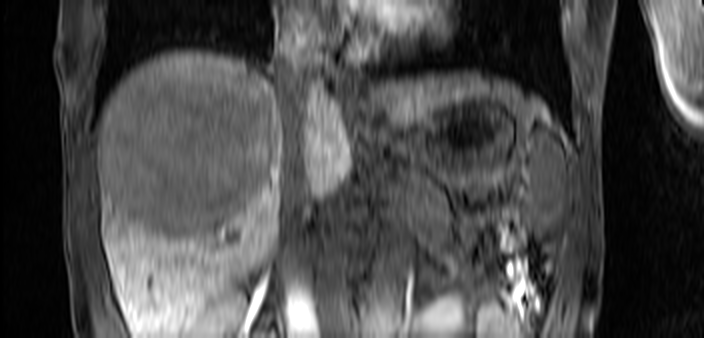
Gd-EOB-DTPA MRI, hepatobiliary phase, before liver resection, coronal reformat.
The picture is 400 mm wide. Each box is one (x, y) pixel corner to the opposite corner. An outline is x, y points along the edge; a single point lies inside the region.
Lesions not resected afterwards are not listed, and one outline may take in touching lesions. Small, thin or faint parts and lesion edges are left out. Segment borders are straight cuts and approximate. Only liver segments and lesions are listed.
S1: (302, 85) to (353, 200). S2 lies at (410, 101). S6 is seen at (100, 200) to (279, 337). S7: (96, 53) to (285, 200). The liver lesion occupies (98, 53) to (277, 242), lying in S7, partly also S6, longest diameter 113 mm here, hypointense to the surrounding liver.